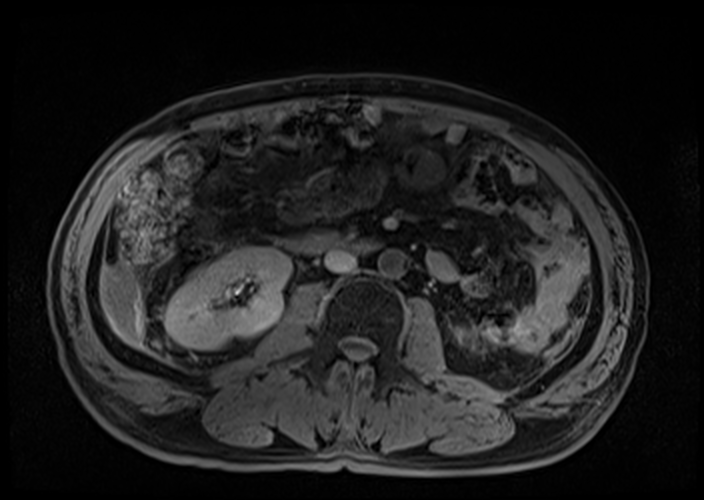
Liver MRI in the hepatobiliary phase after gadoxetic acid, axial slice.
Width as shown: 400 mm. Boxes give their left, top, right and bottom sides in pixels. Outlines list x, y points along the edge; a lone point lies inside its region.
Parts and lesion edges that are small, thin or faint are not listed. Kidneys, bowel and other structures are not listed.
Right paraspinal muscle group: outline (272, 372) (297, 378) (308, 394) (315, 392) (333, 402) (329, 429) (325, 435) (311, 434) (313, 447) (275, 427) (267, 430) (271, 434) (269, 445) (226, 447) (206, 435) (202, 416) (222, 392) (259, 384). The left paraspinal muscle group is seen at outline (394, 392) (427, 392) (452, 402) (495, 406) (511, 418) (513, 433) (473, 451) (432, 451) (443, 435) (395, 449) (384, 449) (383, 437) (366, 443) (364, 408) (370, 400) (389, 406).